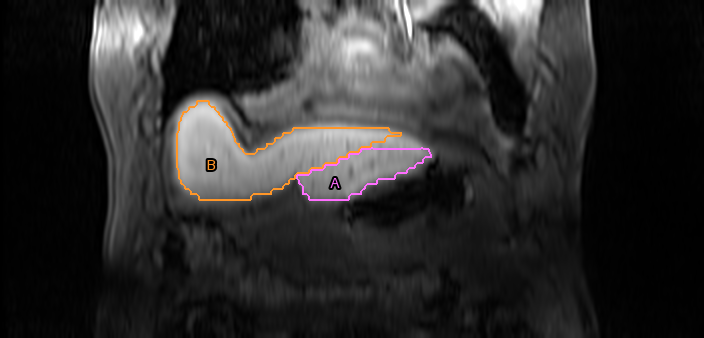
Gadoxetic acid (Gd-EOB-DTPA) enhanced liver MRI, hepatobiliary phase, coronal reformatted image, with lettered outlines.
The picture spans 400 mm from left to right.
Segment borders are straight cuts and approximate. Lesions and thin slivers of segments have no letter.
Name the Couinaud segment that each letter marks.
A: segment 3
B: segment 4